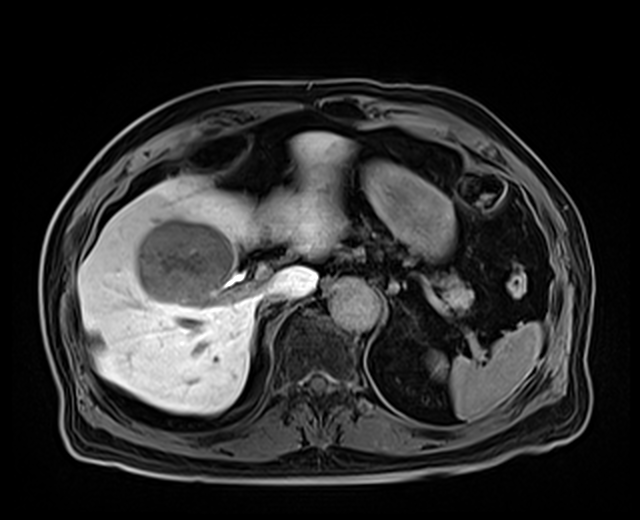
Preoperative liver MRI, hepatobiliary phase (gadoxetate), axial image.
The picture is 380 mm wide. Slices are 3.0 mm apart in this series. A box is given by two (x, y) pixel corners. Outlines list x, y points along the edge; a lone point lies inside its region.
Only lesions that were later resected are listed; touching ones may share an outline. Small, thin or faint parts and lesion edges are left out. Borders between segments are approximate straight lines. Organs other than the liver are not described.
{"segment I": "(264, 266)-(319, 299)", "segment III": "(274, 130)-(355, 259)", "segment IV": "outline (176, 174) (207, 174) (222, 188) (230, 192) (247, 192) (258, 200) (273, 190) (273, 241) (258, 243) (238, 259) (160, 187) (158, 182)", "segment V": "outline (154, 184) (159, 184) (237, 258) (235, 273) (242, 280) (263, 284) (263, 297) (251, 315) (238, 313) (217, 317) (84, 323) (78, 297) (80, 266) (86, 261) (106, 220) (120, 206)", "segment VI": "(84, 314)-(253, 415)", "hepatic lesion": "(136, 218)-(233, 307); located in segment V; 60 mm across on this slice; darker than the surrounding parenchyma"}